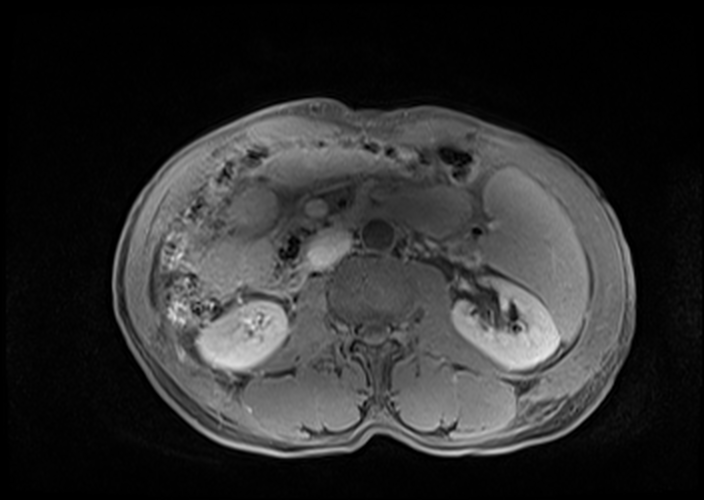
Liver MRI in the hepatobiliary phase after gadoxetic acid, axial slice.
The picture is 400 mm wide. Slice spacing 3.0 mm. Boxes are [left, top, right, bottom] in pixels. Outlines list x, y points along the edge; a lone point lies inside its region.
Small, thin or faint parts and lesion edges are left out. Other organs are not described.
Spleen: [484, 166, 587, 341]. The right paraspinal muscle group (erector spinae) is seen at [242, 362, 363, 439]. Left paraspinal muscle group (erector spinae): [388, 356, 511, 439].